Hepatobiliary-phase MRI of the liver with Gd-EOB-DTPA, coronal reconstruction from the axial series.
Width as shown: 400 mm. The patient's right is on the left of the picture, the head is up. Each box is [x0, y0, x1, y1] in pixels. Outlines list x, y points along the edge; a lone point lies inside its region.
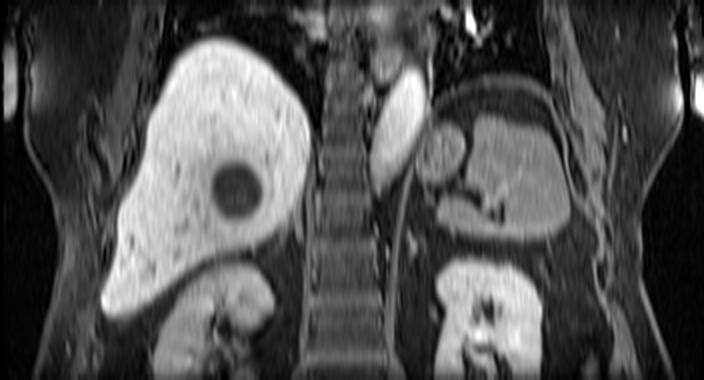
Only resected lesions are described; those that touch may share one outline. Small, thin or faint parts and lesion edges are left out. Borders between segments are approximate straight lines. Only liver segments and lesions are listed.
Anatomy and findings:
- S6: (163, 231)
- S7: (226, 118)
No lesion that was later resected is cut by this slice.